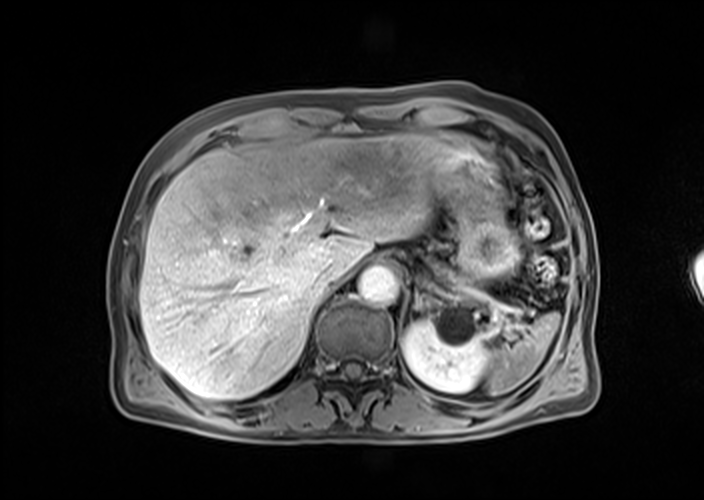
Gd-EOB-DTPA MRI, hepatobiliary phase, before liver resection, axial slice.
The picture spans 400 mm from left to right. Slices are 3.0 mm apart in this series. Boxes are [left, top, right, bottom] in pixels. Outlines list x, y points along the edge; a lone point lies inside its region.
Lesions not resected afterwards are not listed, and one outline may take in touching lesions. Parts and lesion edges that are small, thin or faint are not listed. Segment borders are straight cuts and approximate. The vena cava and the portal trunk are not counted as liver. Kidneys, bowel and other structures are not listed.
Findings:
- Liver: [142, 134, 455, 397]
- Spleen: outline 550,314 559,316 557,331 545,348 537,367 509,389 492,391 488,384 502,358 514,349 516,342 529,342 536,335 536,320
This slice passes through no resected lesion.